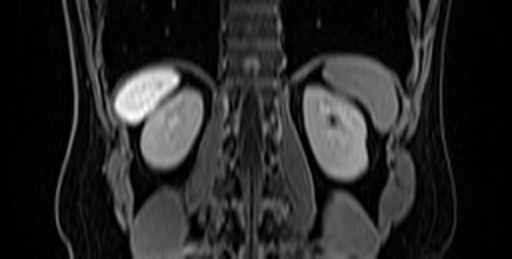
Gd-EOB-DTPA MRI, hepatobiliary phase, before liver resection, coronal reformat.
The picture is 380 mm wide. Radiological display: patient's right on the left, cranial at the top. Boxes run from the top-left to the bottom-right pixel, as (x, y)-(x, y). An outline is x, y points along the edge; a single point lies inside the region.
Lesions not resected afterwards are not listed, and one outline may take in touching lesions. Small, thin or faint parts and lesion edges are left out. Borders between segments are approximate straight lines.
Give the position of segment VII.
Outline (154, 65) (167, 65) (177, 74) (177, 83) (168, 92) (120, 92) (131, 77) (140, 73) (142, 69) (152, 69).
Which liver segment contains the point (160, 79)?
Segment VII.
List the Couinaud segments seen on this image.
Segments VI and VII.
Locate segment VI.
Outline (119, 93) (165, 93) (165, 95) (161, 96) (157, 104) (149, 112) (145, 112) (139, 120) (126, 120) (124, 116) (120, 116) (116, 108) (116, 98).
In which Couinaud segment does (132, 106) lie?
Segment VI.